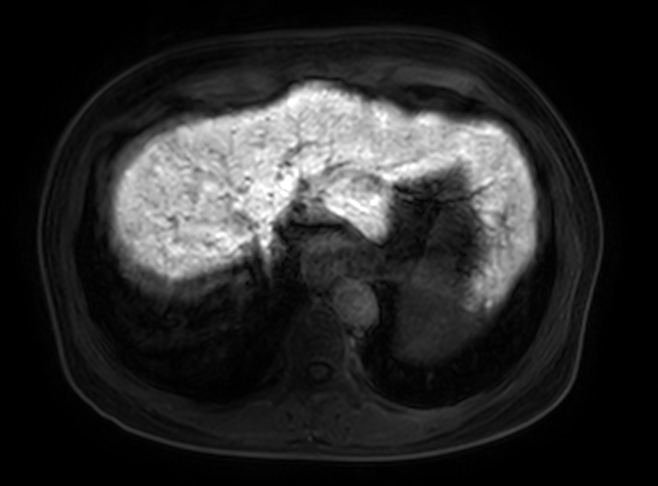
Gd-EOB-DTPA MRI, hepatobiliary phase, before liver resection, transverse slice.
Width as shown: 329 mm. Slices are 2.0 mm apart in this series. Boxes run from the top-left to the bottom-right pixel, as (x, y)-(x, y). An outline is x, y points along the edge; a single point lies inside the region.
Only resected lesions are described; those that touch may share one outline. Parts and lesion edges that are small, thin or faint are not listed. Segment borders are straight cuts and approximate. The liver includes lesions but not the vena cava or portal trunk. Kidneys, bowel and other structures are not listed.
Located structures:
- Liver: (112, 82)-(535, 309)
- Spleen: (398, 286)-(469, 357)
No resected lesion lies on this slice.